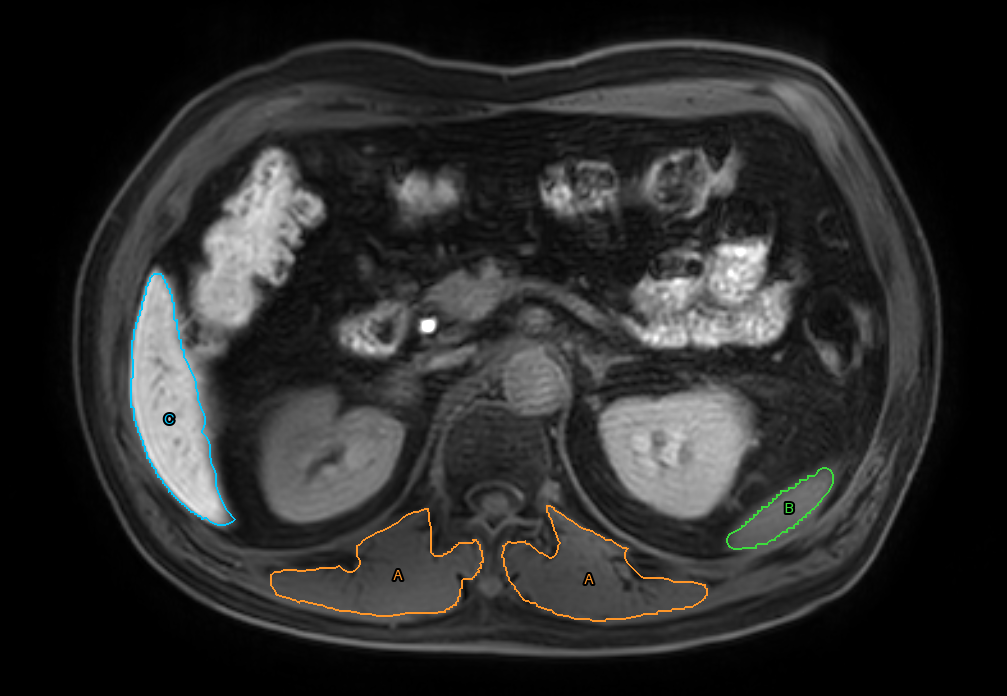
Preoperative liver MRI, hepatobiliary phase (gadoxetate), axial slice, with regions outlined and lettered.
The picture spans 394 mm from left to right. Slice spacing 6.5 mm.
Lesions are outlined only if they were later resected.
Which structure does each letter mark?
A: paraspinal muscle group (erector spinae)
B: spleen
C: liver